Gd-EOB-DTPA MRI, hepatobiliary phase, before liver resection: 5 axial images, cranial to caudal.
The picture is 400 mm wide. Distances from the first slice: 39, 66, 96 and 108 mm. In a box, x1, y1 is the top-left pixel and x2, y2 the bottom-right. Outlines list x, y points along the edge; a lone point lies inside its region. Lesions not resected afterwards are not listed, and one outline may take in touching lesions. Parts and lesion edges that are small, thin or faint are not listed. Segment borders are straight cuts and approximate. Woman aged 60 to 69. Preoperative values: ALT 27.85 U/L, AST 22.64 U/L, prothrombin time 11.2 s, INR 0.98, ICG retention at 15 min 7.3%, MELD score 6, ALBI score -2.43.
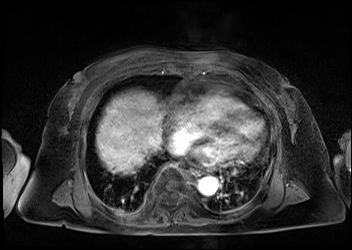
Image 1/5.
Cuts segments IV, VII and VIII.
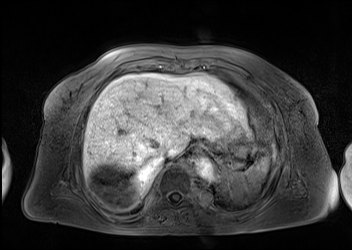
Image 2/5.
Cuts segments I, II, IV, VII and VIII. Focal liver lesion at x1=87 y1=163 x2=138 y2=208, in segment VII, measuring 62 mm on this slice, darker than the surrounding parenchyma.
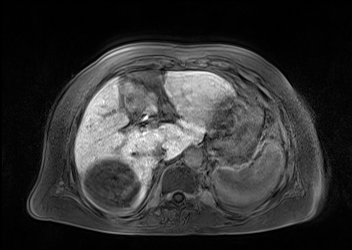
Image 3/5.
Cuts segments I, III, IV, V and VI. Focal liver lesion at x1=82 y1=158 x2=141 y2=212, located in segment VI, 70 mm across on this slice, hypointense to the surrounding liver.
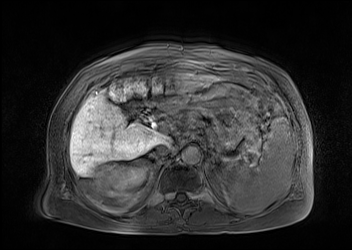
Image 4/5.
Cuts segments I, V and VI. Focal liver lesion at x1=90 y1=175 x2=125 y2=205, located in segment VI, measuring 44 mm on this slice.
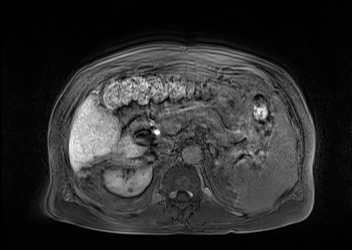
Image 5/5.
Cuts segments V and VI.
Overall: focal liver lesion in segments VI and VII, up to 70 mm across; later resected. Histology of the resected specimen: hepatocellular carcinoma following transcatheter arterial chemoembolization treatment. Non-tumoral liver on pathology: fibrosis or cirrhosis.
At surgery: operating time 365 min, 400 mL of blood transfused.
No post-hepatectomy liver failure of grade B or C was recorded.